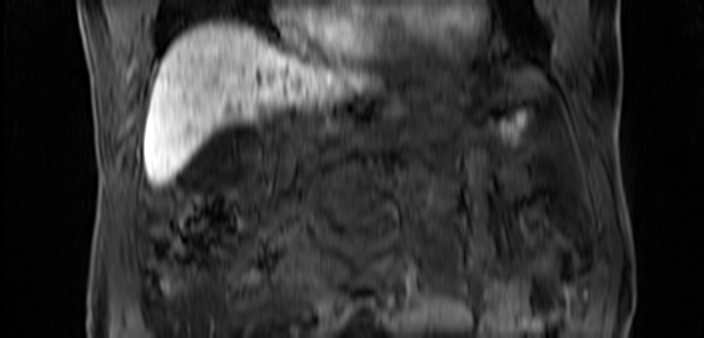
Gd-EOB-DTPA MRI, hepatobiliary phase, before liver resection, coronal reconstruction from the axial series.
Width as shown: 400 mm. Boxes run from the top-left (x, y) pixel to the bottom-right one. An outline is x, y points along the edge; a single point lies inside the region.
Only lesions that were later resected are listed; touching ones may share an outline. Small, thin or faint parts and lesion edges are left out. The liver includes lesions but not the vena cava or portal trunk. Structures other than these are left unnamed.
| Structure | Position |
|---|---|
| liver | outline 207,21 246,26 277,53 308,63 311,69 366,69 379,83 374,89 345,94 342,99 325,99 322,105 283,105 268,115 257,115 255,120 229,120 226,126 213,126 177,172 155,184 148,178 144,162 152,91 170,48 179,37 |
No lesion that was later resected is cut by this slice.